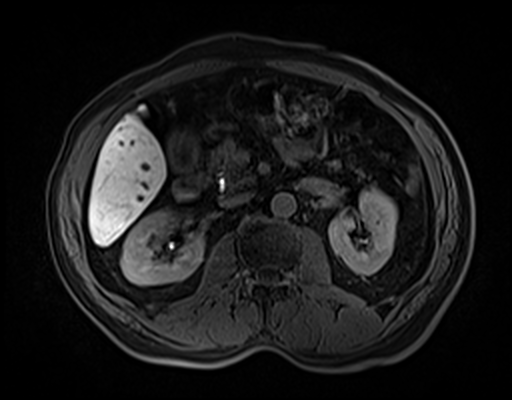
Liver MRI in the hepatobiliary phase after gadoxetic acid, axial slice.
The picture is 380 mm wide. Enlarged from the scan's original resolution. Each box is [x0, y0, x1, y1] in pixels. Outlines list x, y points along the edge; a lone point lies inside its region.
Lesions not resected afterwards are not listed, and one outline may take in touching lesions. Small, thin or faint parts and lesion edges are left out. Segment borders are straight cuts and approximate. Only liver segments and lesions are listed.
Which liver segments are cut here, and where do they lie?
Segment 5 occupies outline 128,116 135,118 159,144 165,160 165,179 159,189 144,189 131,193 92,193 102,146 112,130. Segment 6 is seen at outline 144,190 157,191 141,213 111,243 96,243 90,231 92,194 131,194.
No resected lesion lies on this slice.